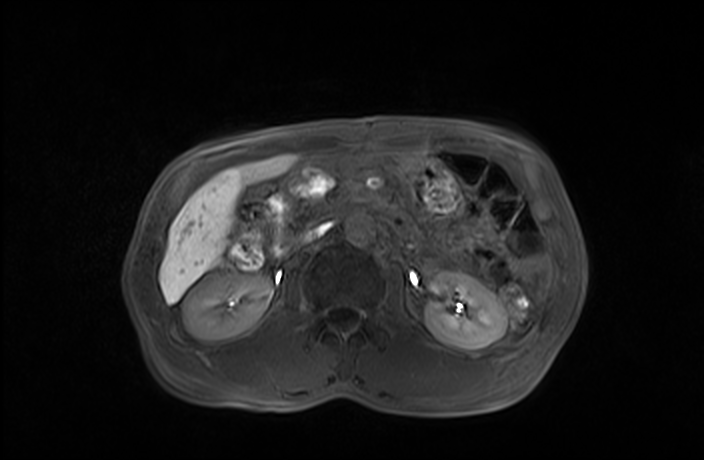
Hepatobiliary-phase MRI of the liver with Gd-EOB-DTPA, axial slice.
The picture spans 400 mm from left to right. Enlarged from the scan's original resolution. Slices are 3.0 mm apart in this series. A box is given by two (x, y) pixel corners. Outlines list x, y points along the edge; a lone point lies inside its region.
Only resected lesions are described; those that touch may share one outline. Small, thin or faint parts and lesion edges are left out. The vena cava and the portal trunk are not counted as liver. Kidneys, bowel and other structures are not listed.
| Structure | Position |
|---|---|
| liver | outline (278, 154) (295, 154) (295, 163) (273, 177) (245, 186) (231, 206) (223, 247) (219, 250) (219, 263) (192, 281) (175, 303) (166, 303) (158, 283) (158, 270) (172, 222) (184, 202) (226, 168) (255, 164) |
| right paraspinal muscle group (erector spinae) | (277, 365) |
| left paraspinal muscle group (erector spinae) | outline (396, 336) (413, 340) (438, 354) (481, 362) (489, 375) (481, 385) (449, 397) (404, 399) (364, 391) (356, 375) (356, 356) (360, 348) (373, 346) (381, 352) (386, 342) |